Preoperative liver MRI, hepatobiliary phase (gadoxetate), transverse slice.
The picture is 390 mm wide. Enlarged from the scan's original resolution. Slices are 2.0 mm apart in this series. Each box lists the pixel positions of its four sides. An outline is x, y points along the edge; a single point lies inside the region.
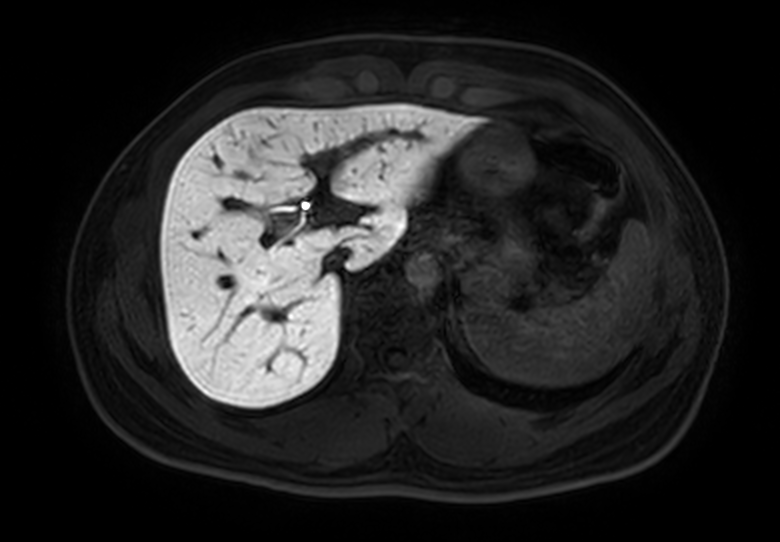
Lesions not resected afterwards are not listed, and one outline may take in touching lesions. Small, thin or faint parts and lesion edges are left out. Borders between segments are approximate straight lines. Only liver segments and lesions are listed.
Segment I: (377, 235). Segment III: (385, 155). Segment IV lies at (272, 144). Segment VII is seen at (255, 340). Segment VIII: (215, 209).
This slice passes through no resected lesion.